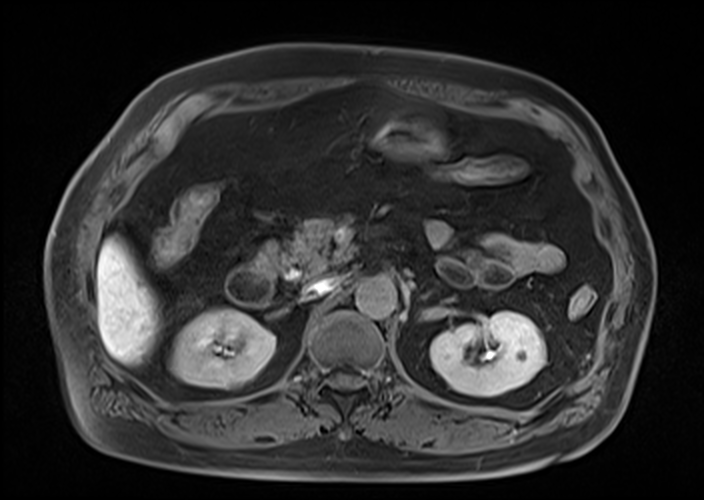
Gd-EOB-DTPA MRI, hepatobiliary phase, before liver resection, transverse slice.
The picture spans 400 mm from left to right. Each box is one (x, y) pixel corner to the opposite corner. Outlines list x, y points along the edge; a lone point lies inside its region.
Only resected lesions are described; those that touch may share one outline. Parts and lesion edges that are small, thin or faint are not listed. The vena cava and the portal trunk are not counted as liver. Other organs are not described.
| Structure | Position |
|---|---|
| liver | outline 112,230 127,242 157,308 155,341 147,357 135,367 126,367 116,361 98,335 98,258 102,240 |
| right paraspinal muscle group | outline 278,400 289,400 302,416 313,416 314,406 327,406 335,412 337,423 322,425 311,437 281,443 271,437 256,437 249,445 194,441 176,427 176,418 188,414 206,410 249,414 |
| left paraspinal muscle group | outline 400,404 415,406 452,424 491,422 503,424 505,431 493,443 469,451 410,451 387,441 366,439 350,421 356,408 373,408 373,415 383,420 |
No resected lesion lies on this slice.